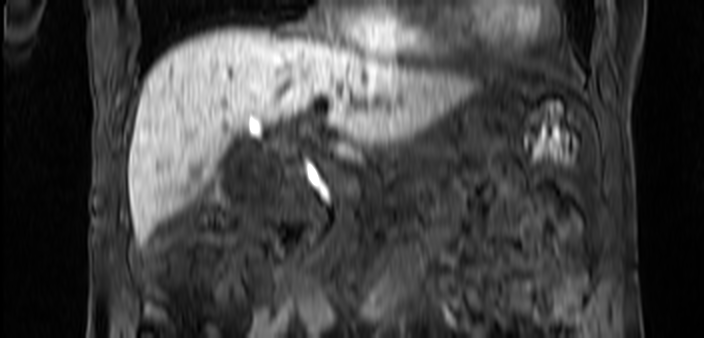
Liver MRI in the hepatobiliary phase after gadoxetic acid, coronal reformat.
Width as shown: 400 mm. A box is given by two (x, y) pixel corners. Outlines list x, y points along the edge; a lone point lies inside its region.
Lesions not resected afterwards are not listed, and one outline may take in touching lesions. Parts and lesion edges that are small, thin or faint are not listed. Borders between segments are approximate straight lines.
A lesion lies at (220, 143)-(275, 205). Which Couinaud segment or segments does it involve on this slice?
Segment 5.
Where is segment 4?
Outline (290, 37) (298, 37) (301, 42) (320, 42) (323, 48) (331, 48) (337, 53) (329, 93) (313, 99) (304, 115) (286, 115) (288, 70) (292, 61).
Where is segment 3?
(328, 116)-(435, 142).
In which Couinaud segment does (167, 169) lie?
Segment 5.
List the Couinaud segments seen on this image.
Segments 2, 3, 4, 5 and 8.